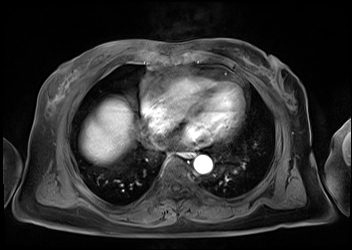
Preoperative liver MRI, hepatobiliary phase (gadoxetate): 6 axial slices through the liver, ordered from head to feet.
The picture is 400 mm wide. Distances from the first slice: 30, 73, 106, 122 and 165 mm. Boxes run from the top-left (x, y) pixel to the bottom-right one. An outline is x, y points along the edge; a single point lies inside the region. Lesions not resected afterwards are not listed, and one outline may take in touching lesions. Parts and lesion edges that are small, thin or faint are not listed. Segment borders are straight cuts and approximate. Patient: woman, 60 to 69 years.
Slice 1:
Cuts segments 4, 7 and 8.
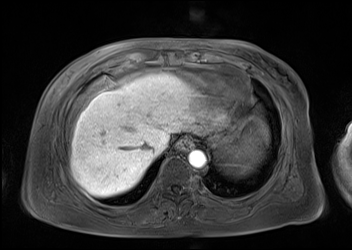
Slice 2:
Cuts segments 1, 2, 4, 7 and 8.
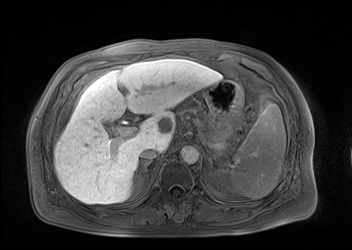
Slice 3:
Cuts segments 1, 3, 4, 5 and 6. Lesion at (157, 116) to (173, 134), lying in segment 1, longest diameter 22 mm here, darker than the surrounding parenchyma.
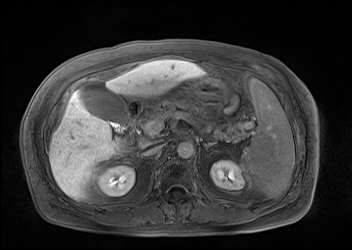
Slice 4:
Cuts segments 3, 5 and 6.
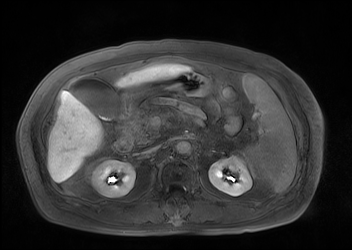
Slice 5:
Cuts segments 3, 5 and 6.
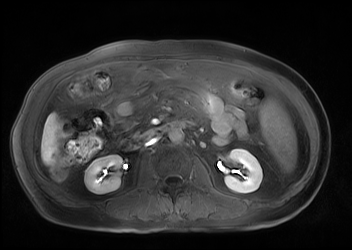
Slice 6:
Cuts the liver.
Summary: lesion in segment 1, up to 22 mm across; later resected. Pathology result on record: hepatocellular carcinoma. Non-tumoral liver on pathology: fibrosis or cirrhosis.